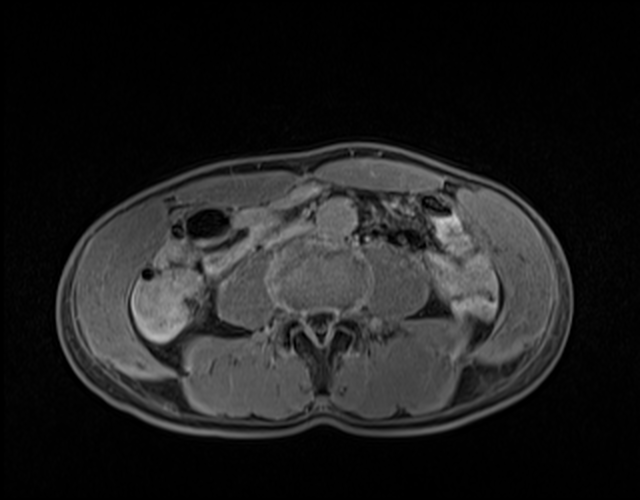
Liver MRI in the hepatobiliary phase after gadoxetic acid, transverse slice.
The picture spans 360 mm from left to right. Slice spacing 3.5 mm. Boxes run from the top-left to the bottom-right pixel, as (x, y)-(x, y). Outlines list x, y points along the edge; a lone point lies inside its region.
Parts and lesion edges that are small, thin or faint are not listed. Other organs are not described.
{"right paraspinal musculature": "outline (246, 348) (261, 348) (272, 360) (285, 352) (303, 362) (309, 380) (309, 401) (283, 417) (253, 413) (230, 415) (223, 411) (206, 413) (194, 405) (186, 391) (188, 378) (198, 372) (209, 372) (224, 356) (233, 356)", "left paraspinal musculature": "outline (400, 338) (435, 348) (451, 362) (455, 377) (443, 401) (425, 411) (406, 409) (400, 403) (385, 415) (368, 415) (332, 397) (330, 384) (348, 352) (369, 356) (370, 346) (387, 352) (390, 342)"}